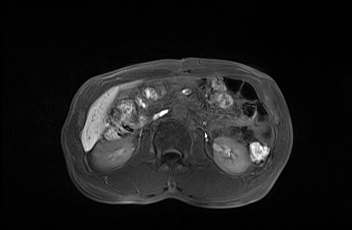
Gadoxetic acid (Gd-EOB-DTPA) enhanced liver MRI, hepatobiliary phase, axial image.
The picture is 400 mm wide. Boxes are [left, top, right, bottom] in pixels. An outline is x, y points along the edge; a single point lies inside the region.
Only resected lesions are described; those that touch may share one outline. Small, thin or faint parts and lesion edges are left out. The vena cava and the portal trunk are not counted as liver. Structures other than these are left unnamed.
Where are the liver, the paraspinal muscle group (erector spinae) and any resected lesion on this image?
The liver is seen at outline 135,80 139,80 139,83 132,85 129,88 120,89 113,97 104,118 101,135 88,151 84,150 81,141 81,131 84,128 86,118 92,104 115,85 121,85. The right paraspinal muscle group (erector spinae) is seen at [105, 166, 167, 195]. The left paraspinal muscle group (erector spinae) is seen at [176, 168, 242, 197].
This slice passes through no resected lesion.